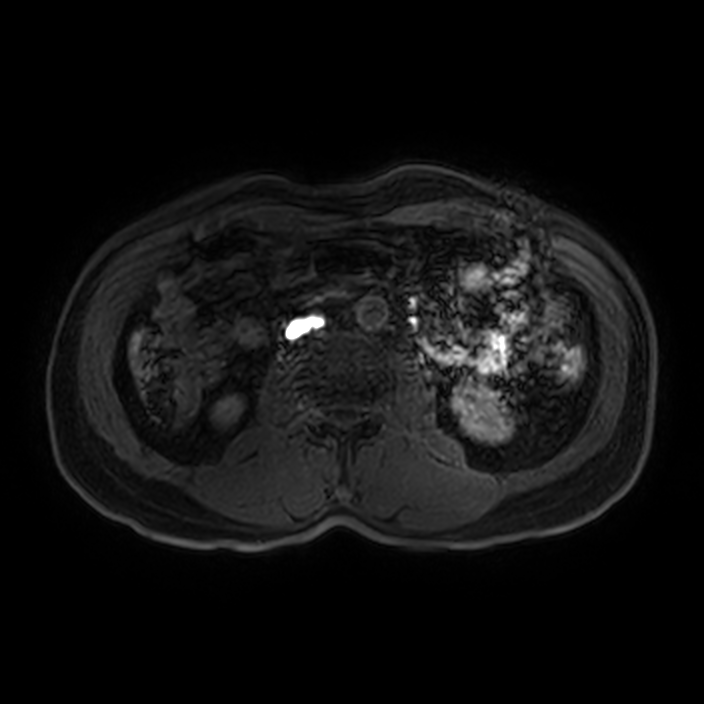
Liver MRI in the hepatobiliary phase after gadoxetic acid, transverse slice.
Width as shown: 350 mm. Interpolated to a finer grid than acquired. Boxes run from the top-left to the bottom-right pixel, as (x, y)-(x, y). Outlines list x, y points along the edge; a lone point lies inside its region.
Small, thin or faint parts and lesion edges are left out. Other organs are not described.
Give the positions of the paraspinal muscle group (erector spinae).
The right paraspinal muscle group (erector spinae) is seen at outline (280, 436) (293, 436) (308, 448) (329, 444) (337, 454) (335, 477) (325, 490) (321, 507) (305, 517) (294, 515) (287, 521) (244, 519) (220, 509) (204, 495) (202, 478) (206, 472) (255, 464) (266, 455) (270, 442). The left paraspinal muscle group (erector spinae) is seen at outline (388, 432) (399, 432) (408, 448) (425, 446) (442, 462) (495, 476) (501, 486) (497, 501) (459, 525) (406, 523) (366, 509) (360, 456) (364, 446) (383, 442).